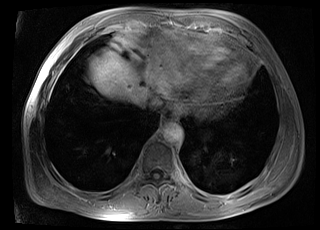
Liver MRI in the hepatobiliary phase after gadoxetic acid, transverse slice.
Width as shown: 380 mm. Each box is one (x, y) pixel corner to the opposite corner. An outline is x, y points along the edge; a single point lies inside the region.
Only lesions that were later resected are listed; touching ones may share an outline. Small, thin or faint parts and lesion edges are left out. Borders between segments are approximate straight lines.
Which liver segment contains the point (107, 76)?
Segment VIII (right anterior section, superior).
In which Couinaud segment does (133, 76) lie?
Segment IV (left medial section).
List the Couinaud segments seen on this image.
Segments IV and VIII.